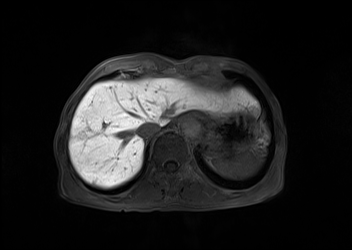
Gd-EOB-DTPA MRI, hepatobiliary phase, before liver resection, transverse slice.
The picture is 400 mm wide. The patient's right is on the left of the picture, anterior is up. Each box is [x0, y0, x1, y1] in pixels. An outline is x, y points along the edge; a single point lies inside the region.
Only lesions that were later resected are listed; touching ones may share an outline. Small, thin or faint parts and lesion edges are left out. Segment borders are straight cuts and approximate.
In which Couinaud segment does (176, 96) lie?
Segment II.
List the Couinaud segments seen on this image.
Segments II, IV, VII and VIII.
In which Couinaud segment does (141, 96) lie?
Segment IV.
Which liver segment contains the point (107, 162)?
Segment VII.